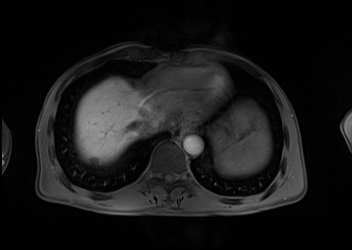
Gadoxetic acid (Gd-EOB-DTPA) enhanced liver MRI, hepatobiliary phase, axial image.
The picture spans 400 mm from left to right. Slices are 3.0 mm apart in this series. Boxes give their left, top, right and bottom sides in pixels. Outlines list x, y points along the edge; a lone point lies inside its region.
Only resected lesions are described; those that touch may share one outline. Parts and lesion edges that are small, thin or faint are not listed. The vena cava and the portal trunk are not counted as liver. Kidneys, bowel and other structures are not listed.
The liver occupies outline (112, 78) (121, 78) (130, 86) (143, 94) (152, 107) (152, 112) (131, 122) (131, 125) (137, 131) (137, 138) (127, 143) (113, 159) (103, 163) (93, 163) (81, 155) (77, 146) (77, 112) (84, 96) (89, 91). Spleen: outline (260, 135) (265, 138) (265, 153) (263, 159) (260, 161) (260, 163) (257, 164) (255, 168) (240, 170) (239, 172) (233, 172) (232, 170) (225, 168) (224, 162) (229, 154) (240, 149) (250, 138).
This slice passes through no resected lesion.